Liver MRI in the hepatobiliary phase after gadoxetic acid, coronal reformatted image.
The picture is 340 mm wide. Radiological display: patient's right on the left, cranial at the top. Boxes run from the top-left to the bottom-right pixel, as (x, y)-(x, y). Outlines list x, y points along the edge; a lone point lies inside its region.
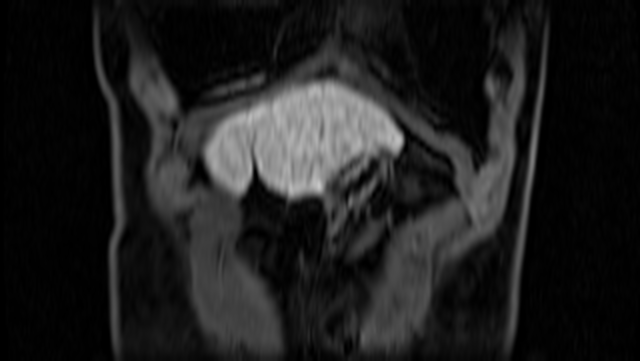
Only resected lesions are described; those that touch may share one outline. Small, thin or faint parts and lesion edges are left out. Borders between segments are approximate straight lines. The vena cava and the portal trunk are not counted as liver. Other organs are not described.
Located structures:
- Liver: (206, 79)-(401, 196)